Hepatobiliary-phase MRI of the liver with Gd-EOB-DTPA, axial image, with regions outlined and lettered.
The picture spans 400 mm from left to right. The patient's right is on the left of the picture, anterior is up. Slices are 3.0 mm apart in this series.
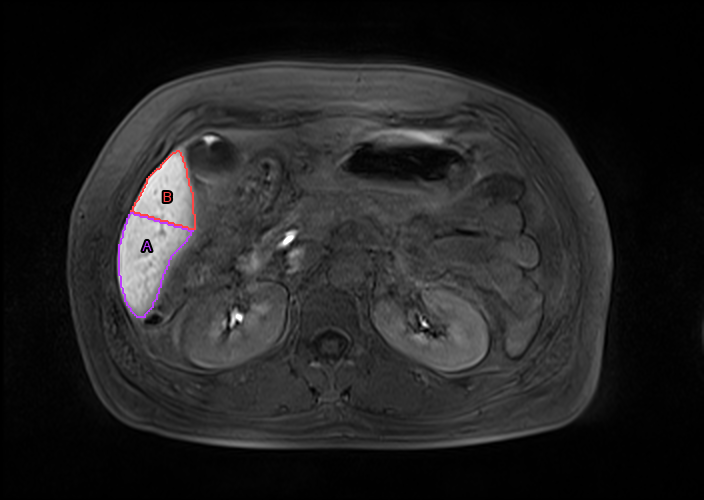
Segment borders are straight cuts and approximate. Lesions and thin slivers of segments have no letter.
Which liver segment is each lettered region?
A: segment VI (right posterior section, inferior)
B: segment V (right anterior section, inferior)